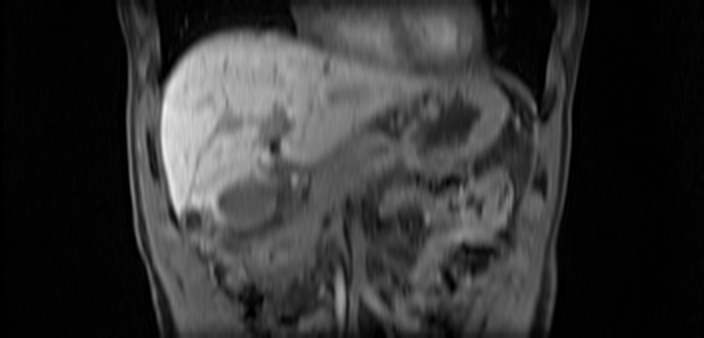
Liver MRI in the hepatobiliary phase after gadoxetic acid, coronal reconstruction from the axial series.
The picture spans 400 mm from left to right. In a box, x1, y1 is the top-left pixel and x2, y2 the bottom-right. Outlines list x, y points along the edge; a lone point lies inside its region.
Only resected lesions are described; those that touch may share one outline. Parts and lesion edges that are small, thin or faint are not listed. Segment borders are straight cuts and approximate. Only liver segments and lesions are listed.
Couinaud segment II is seen at outline 320,53 327,58 356,58 359,63 374,63 377,69 394,69 397,74 408,74 411,79 426,79 429,88 422,94 401,94 394,105 383,105 380,110 304,110 318,83. Couinaud segment III occupies outline 303,111 375,111 375,114 347,131 343,141 336,142 325,157 313,157 310,163 299,163 296,157 282,157 280,149 282,138 298,125 296,117. Couinaud segment IV is seen at outline 215,32 274,32 319,53 307,104 263,122 269,151 257,159 283,186 269,220 307,225 261,231 252,263 196,246 214,220 194,205 190,165 212,98. Couinaud segment V is seen at outline 165,116 203,116 199,151 191,154 195,162 189,165 195,175 195,188 189,196 193,205 187,205 182,216 174,209 164,162 160,122. Couinaud segment VIII: outline 205,37 213,37 213,72 207,80 207,93 211,98 203,107 203,115 163,116 170,75 184,54. The liver lesion is seen at outline 255,174 264,174 267,180 283,186 275,209 267,212 269,220 264,226 225,226 216,204 220,191 225,185 240,185 242,180 252,180, lying in Couinaud segment IV, 40 mm across on this slice, darker than the surrounding parenchyma.